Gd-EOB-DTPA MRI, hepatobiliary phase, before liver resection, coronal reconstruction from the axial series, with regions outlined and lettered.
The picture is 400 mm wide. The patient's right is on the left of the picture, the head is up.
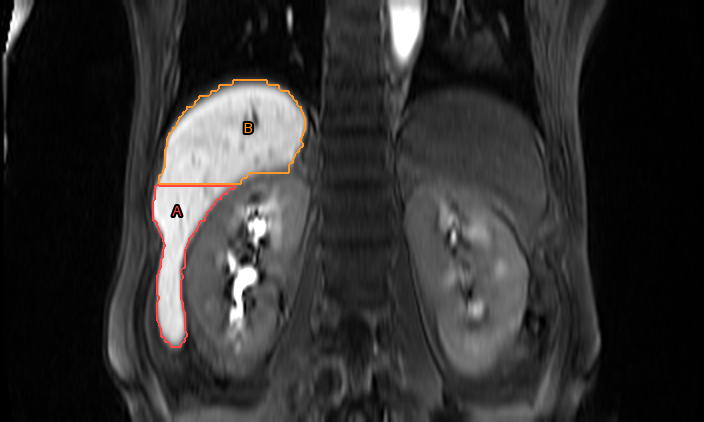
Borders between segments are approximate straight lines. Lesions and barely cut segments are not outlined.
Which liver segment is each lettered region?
A: S6
B: S7